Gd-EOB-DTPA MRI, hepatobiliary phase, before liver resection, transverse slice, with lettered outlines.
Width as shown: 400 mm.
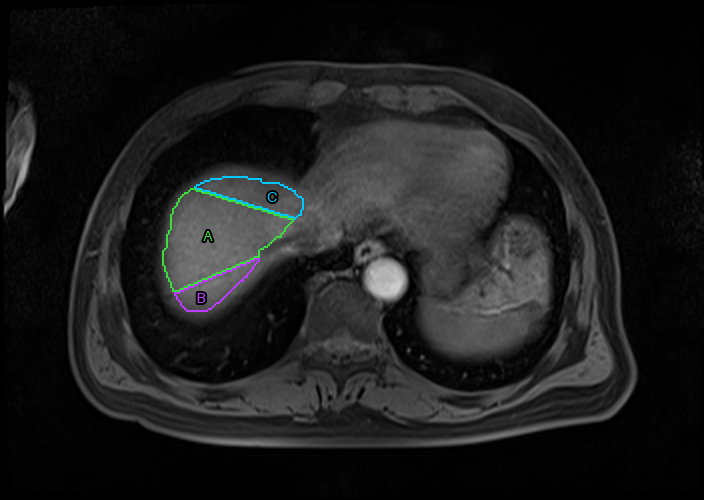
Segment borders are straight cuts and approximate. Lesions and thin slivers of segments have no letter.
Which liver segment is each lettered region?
A: Couinaud segment VIII
B: Couinaud segment VII
C: Couinaud segment IV